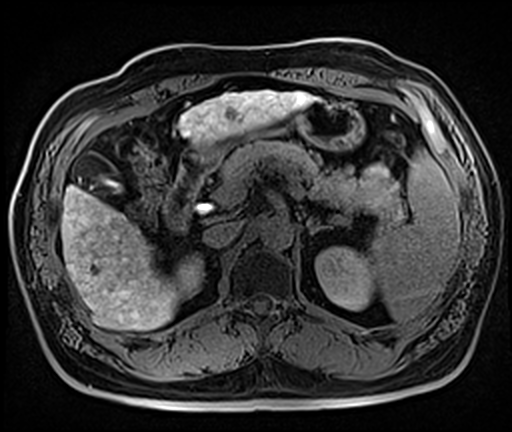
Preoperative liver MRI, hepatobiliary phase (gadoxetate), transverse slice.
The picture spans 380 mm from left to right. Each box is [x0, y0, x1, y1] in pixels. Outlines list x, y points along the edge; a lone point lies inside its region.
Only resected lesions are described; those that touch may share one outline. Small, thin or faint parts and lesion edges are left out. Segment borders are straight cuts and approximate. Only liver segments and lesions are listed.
Segment III: outline 256,90 305,92 313,96 313,101 303,107 292,109 283,117 244,129 239,133 224,135 213,141 194,141 191,137 182,135 180,118 190,108 222,94. Segment V occupies outline 70,186 123,214 125,219 137,228 149,248 149,261 70,273 64,259 62,243 64,196. Segment VI is seen at outline 140,262 149,262 151,271 159,281 173,292 171,317 165,323 151,329 116,329 98,325 94,321 94,312 80,295 70,274. The focal liver lesion occupies outline 228,108 237,108 239,110 239,117 237,119 228,119 226,117 226,110, lying in segment III, 11 mm across on this slice, hypointense to the surrounding liver.